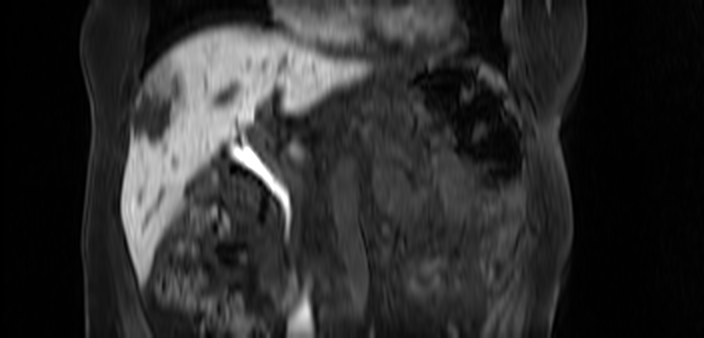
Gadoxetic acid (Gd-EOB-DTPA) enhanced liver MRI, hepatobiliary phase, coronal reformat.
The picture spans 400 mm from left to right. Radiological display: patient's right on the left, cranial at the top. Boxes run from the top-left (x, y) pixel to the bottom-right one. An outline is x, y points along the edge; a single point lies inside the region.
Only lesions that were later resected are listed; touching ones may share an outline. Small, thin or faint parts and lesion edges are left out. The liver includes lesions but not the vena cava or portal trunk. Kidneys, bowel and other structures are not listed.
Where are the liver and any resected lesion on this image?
The liver is seen at outline 225,21 250,21 259,32 290,42 295,53 320,53 331,63 371,67 313,99 308,110 285,110 278,94 267,94 255,105 245,130 213,154 219,167 189,175 183,209 171,217 171,230 161,233 139,284 122,220 128,112 168,48 191,32. The focal liver lesion is seen at outline 171,69 180,69 183,77 177,80 181,88 177,91 173,101 169,125 163,133 163,141 137,142 132,117 142,91 166,90 168,85 172,83, measuring 48 mm on this slice, hypointense to the surrounding liver.